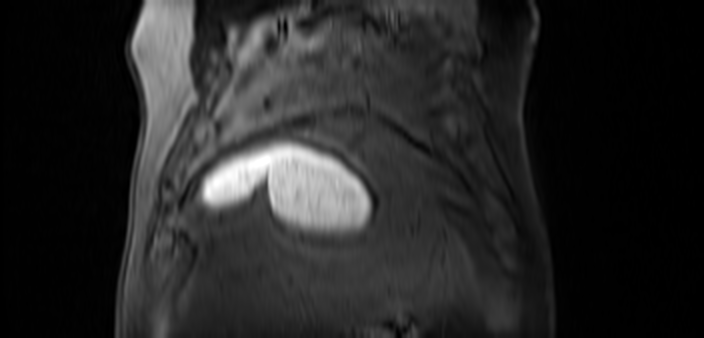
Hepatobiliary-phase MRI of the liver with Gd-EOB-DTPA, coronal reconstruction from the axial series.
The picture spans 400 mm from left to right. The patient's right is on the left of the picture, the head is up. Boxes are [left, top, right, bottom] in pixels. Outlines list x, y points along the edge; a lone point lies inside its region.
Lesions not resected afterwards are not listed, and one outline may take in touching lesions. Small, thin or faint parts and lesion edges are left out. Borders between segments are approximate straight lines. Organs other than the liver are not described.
S2 is seen at outline 282,143 301,143 303,148 314,148 324,158 334,158 343,168 268,168 270,159 278,157. S3: outline 268,169 352,169 353,178 359,180 371,196 373,209 367,217 367,230 359,231 356,237 303,237 300,231 291,231 272,215 266,188. S4 is seen at outline 251,148 277,148 277,157 269,159 267,173 259,188 246,200 237,200 224,210 207,210 206,202 200,199 204,180 215,169 222,169 227,158 248,153.
No resected lesion lies on this slice.